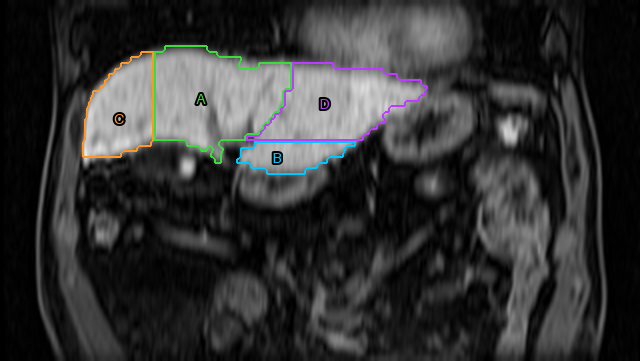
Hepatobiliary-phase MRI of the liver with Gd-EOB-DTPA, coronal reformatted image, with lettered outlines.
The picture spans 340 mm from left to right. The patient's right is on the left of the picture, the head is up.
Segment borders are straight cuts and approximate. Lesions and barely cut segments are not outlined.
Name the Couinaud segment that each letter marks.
A: segment IV (left medial section)
B: segment III (left lateral section, inferior)
C: segment VIII (right anterior section, superior)
D: segment II (left lateral section, superior)